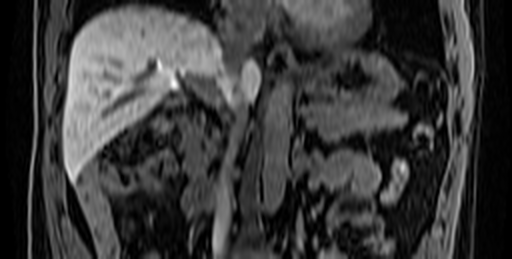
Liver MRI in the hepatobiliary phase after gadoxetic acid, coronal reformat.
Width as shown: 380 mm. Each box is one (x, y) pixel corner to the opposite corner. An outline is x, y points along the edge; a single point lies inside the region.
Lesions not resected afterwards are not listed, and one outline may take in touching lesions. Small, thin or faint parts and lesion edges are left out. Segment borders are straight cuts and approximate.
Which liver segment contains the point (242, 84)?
Segment 1.
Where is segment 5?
(62, 77) to (167, 180).
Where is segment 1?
(216, 57) to (261, 104).
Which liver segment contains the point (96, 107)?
Segment 5.
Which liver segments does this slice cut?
Segments 1, 5 and 8.